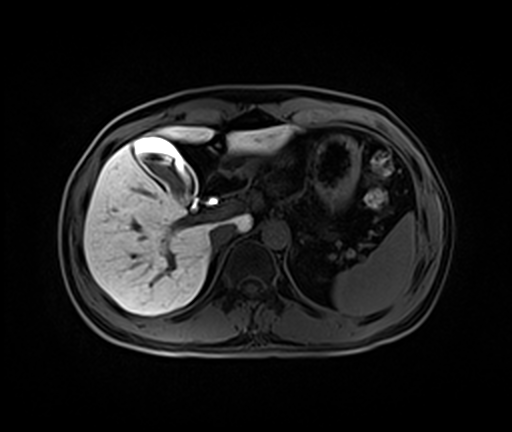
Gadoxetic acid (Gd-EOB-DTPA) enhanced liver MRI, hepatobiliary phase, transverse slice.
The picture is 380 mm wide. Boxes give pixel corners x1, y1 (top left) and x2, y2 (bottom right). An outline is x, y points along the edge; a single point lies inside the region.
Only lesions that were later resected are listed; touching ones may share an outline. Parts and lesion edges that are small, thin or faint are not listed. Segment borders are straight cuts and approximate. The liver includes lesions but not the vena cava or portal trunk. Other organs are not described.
{"liver": "outline 126,144 133,144 131,153 139,167 185,206 187,213 175,222 174,230 194,224 215,224 242,214 253,216 247,233 236,229 233,221 222,223 209,232 205,277 199,293 189,303 157,315 124,309 92,277 86,263 86,218 94,186 102,166 and box x1=152 y1=126 x2=215 y2=141 and box x1=226 y1=124 x2=305 y2=155", "spleen": "outline 408,212 413,214 413,243 411,271 405,291 399,299 375,311 364,311 357,315 346,313 334,301 334,282 342,274 361,266 364,260 373,256 386,243 388,236"}
No lesion that was later resected is cut by this slice.